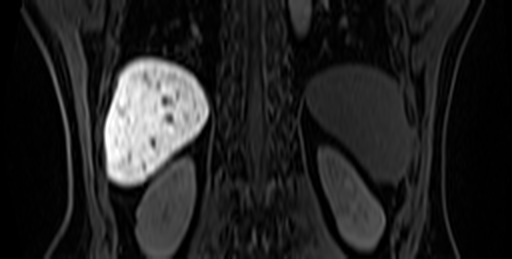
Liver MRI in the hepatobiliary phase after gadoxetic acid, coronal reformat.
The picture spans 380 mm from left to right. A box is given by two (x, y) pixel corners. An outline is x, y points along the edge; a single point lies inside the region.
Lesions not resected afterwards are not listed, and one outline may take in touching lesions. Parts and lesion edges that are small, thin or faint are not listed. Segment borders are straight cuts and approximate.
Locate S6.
Outline (109, 113) (207, 113) (207, 116) (199, 132) (180, 149) (170, 153) (162, 165) (134, 185) (121, 185) (110, 176) (106, 164) (104, 130).
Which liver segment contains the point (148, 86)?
S7.
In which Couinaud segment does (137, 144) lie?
S6.
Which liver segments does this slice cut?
S6 and S7.